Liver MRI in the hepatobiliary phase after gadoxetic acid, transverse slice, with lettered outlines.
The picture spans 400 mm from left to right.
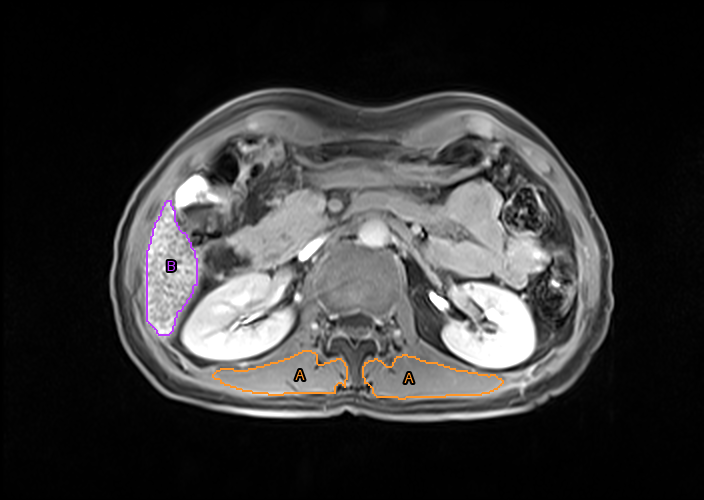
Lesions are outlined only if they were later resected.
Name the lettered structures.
A: back muscle group (paraspinal)
B: liver